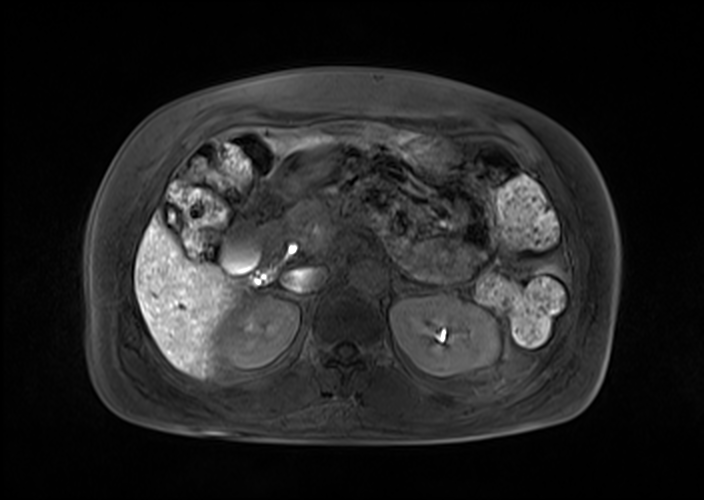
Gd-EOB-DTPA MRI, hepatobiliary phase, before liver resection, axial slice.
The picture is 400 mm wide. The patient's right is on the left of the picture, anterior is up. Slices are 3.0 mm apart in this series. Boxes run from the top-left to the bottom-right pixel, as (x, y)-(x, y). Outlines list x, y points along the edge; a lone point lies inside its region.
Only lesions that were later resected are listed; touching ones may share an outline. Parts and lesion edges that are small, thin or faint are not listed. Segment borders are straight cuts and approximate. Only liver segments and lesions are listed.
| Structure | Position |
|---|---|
| S3 | (286, 145) |
| S5 | (134, 212)-(227, 315) |
| S6 | outline (226, 298) (233, 302) (233, 307) (221, 318) (211, 336) (213, 377) (198, 379) (176, 369) (156, 347) (144, 316) (148, 312) (217, 304) |
This slice passes through no resected lesion.